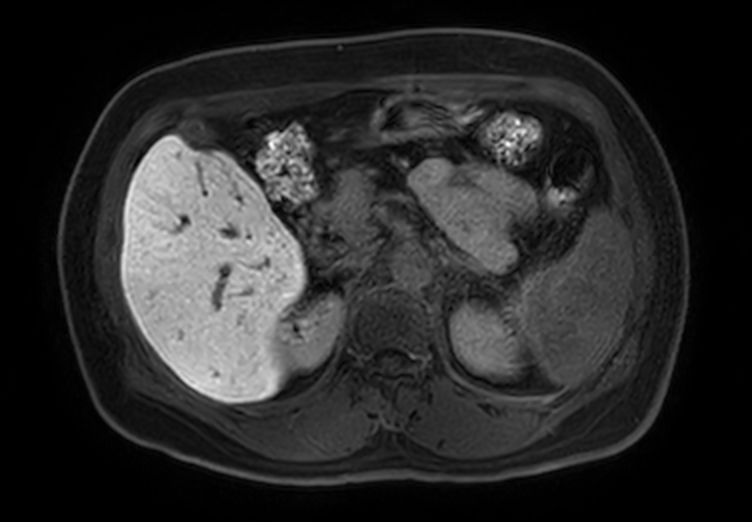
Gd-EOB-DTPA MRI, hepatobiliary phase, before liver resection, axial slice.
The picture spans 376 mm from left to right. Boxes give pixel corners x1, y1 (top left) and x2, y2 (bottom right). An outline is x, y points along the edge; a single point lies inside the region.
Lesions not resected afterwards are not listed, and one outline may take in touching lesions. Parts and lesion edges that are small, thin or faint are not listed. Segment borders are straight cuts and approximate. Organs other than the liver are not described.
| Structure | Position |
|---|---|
| segment 5 | outline 184,120 199,120 213,128 215,143 221,144 241,171 257,184 273,215 295,240 303,275 122,273 124,208 132,178 148,150 |
| segment 6 | outline 122,274 303,276 303,285 283,308 273,336 273,353 279,366 275,391 251,401 222,401 188,385 158,355 140,329 124,293 |
| focal liver lesion | outline 184,120 199,120 213,128 215,132 213,145 203,151 196,151 188,147 178,135 178,126; located in segment 5; measuring 20 mm on this slice; hypointense to the surrounding liver |